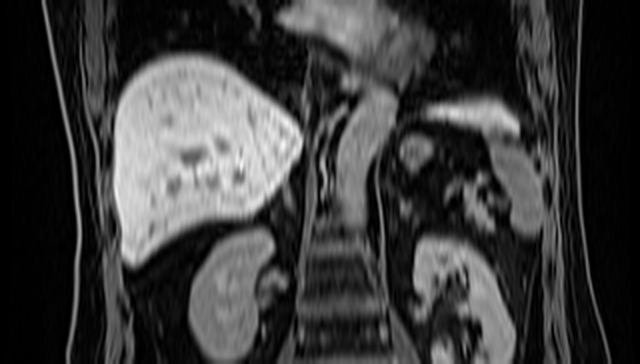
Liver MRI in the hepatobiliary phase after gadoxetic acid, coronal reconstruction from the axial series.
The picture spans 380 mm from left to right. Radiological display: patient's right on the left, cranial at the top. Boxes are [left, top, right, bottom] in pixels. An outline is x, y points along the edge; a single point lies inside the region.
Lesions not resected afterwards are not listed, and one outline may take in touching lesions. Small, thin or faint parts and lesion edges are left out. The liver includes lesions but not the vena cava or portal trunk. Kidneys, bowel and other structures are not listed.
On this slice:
- Liver: outline 174,51 199,51 201,56 224,61 291,117 301,145 271,195 247,216 207,216 205,221 193,221 166,237 142,262 129,262 122,251 122,223 114,190 118,107 138,72 160,56 172,56 and outline 479,96 492,96 511,112 519,127 517,135 512,135 504,125 474,125 472,120 445,120 442,115 426,114 431,106 438,106 441,101 476,101
- Spleen: outline 487,131 502,131 503,145 519,147 533,168 543,221 532,237 529,232 519,232 516,226 512,226 512,198 504,190 500,173 494,165 494,142 490,135 486,135